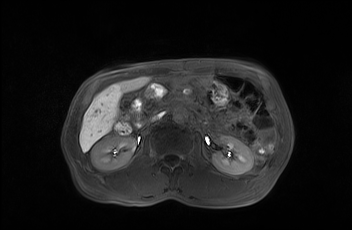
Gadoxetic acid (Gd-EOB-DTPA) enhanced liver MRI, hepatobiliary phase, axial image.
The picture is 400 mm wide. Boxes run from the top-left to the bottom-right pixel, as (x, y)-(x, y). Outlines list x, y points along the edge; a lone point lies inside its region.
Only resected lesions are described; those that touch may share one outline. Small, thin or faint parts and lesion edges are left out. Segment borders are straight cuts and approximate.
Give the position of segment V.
Outline (112, 84) (119, 84) (124, 92) (118, 101) (118, 109) (112, 125) (90, 119) (84, 119) (85, 112) (92, 100).
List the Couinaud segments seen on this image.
Segments IV, V and VI.
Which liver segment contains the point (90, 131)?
Segment VI.
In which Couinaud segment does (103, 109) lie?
Segment V.